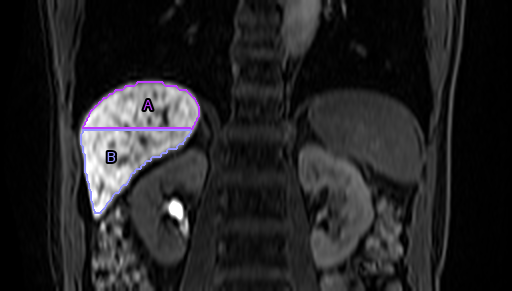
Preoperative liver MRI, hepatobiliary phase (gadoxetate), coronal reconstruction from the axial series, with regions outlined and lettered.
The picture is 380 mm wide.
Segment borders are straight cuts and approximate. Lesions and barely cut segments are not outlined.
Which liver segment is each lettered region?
A: segment VII (right posterior section, superior)
B: segment VI (right posterior section, inferior)